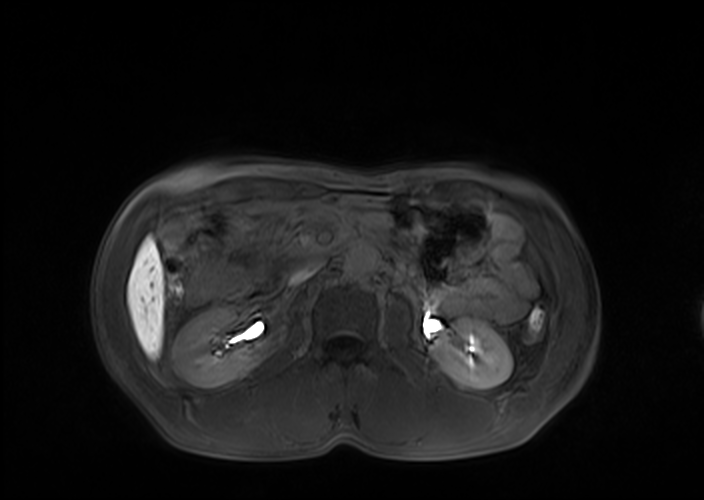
Liver MRI in the hepatobiliary phase after gadoxetic acid, axial slice.
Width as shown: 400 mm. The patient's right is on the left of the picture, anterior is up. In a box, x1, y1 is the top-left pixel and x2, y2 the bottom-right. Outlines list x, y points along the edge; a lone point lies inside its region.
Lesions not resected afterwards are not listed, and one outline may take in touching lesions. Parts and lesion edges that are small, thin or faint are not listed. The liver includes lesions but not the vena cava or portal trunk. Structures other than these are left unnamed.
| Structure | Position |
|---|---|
| liver | outline 148,236 151,236 161,262 163,282 163,323 155,357 150,357 138,341 128,309 128,278 136,254 |
| right paraspinal muscle group (erector spinae) | outline 306,368 322,376 333,370 343,388 339,403 329,414 329,429 319,437 275,447 240,447 198,421 196,408 206,396 255,390 |
| left paraspinal muscle group (erector spinae) | outline 376,362 393,362 404,372 425,378 426,382 483,400 491,408 487,425 475,435 451,443 424,443 421,439 392,441 370,435 360,427 360,418 350,403 350,382 360,368 369,372 |
No resected lesion lies on this slice.